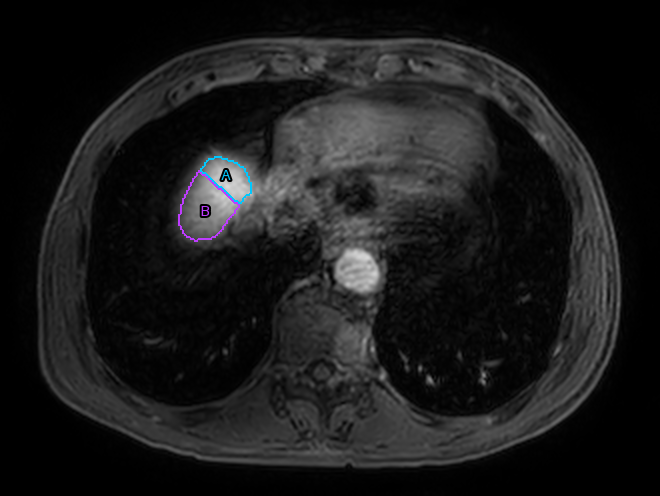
Liver MRI in the hepatobiliary phase after gadoxetic acid, axial slice, with lettered outlines.
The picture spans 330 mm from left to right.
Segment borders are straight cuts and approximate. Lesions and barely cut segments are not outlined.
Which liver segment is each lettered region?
A: segment IV
B: segment VIII